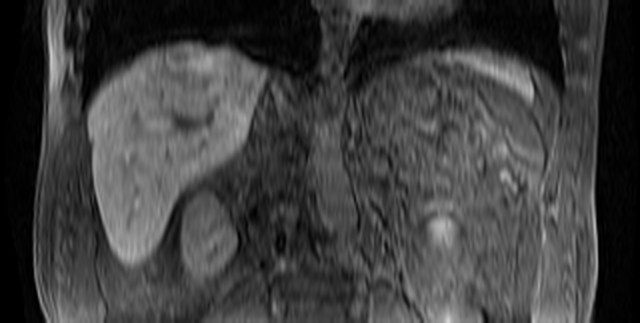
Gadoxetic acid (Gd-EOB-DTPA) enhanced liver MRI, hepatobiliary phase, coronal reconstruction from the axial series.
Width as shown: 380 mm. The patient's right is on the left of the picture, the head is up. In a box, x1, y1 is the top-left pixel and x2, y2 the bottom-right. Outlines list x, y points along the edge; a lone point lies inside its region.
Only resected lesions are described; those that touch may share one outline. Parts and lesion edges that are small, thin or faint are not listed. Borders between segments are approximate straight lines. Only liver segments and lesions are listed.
Couinaud segment II: (504, 67). Couinaud segment VI lies at (142, 156). Couinaud segment VII lies at (186, 73). The liver lesion lies at x1=164 y1=40 x2=221 y2=80, located in Couinaud segment VII, 36 mm across on this slice.